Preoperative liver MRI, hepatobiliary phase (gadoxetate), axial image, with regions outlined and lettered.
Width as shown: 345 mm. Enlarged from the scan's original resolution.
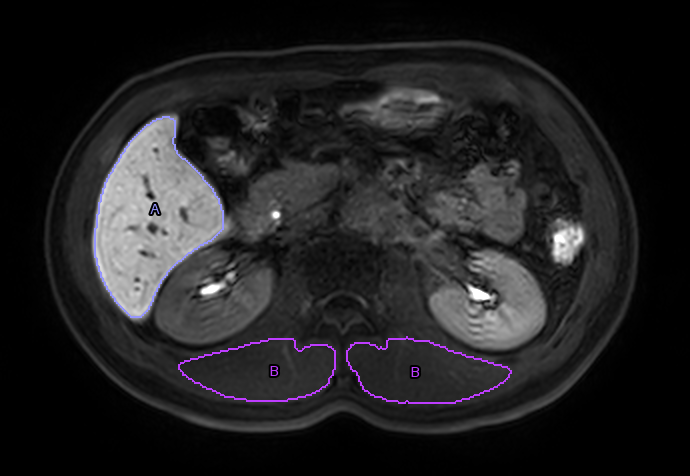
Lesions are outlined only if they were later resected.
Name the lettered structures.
A: liver
B: paraspinal muscle group (erector spinae)